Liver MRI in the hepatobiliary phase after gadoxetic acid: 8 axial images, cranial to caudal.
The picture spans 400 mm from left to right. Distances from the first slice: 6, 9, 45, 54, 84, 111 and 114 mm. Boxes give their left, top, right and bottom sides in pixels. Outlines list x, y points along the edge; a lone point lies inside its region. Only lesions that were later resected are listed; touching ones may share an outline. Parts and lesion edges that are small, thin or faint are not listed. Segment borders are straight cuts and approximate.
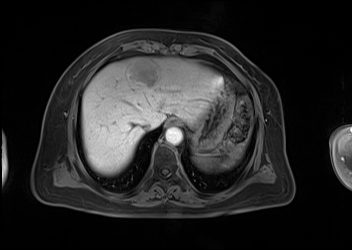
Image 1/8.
Shows segments I, II, IV, VII and VIII. Hepatic lesion at left=126, top=59, right=157, bottom=87, in segment IV, extending into segment II, 37 mm across on this slice, hypointense relative to the liver.
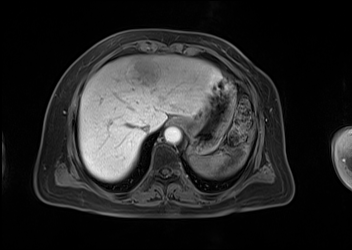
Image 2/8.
Shows segments I, II, IV, VII and VIII. Hepatic lesion at left=125, top=57, right=158, bottom=86, located in segment IV, partly also segment II, measuring 40 mm on this slice.
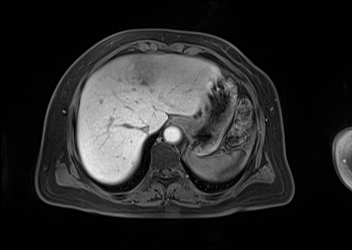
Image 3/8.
Shows segments I, II, IV, VII and VIII. Hepatic lesion at left=126, top=56, right=158, bottom=87, lying in segment IV with extension into segment II, longest diameter 39 mm here.
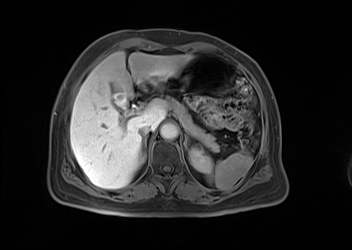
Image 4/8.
Shows segments I, III, IV, V and VI.
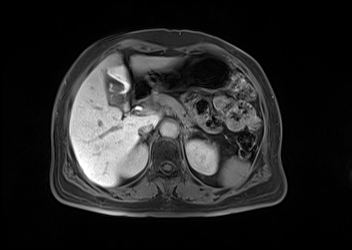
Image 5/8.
Shows segments I, III, IV, V and VI.
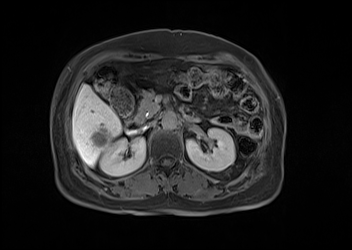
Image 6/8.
Shows segments V and VI.
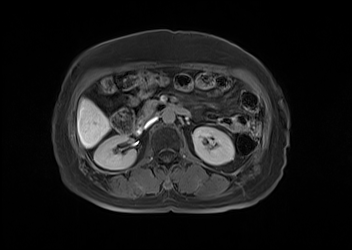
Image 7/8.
Shows the liver.
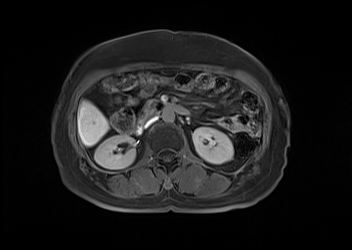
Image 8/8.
Shows the liver.
Impression: hepatic lesion in segment IV, partly also segment II, up to 40 mm across; later resected. Pathology result on record: hepatocellular carcinoma.